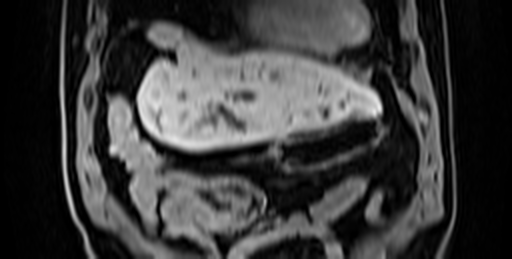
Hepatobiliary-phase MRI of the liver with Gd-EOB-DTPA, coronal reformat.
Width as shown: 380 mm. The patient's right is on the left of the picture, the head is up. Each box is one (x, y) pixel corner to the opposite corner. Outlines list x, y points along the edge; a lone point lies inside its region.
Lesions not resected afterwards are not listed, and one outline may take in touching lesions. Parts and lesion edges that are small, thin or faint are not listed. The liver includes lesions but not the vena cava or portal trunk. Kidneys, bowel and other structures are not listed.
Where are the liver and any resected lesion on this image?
The liver lies at outline 155,24 184,28 180,40 202,40 221,57 250,49 307,49 307,57 321,57 325,65 339,65 343,73 364,81 383,112 349,116 333,128 295,128 287,136 296,141 248,145 214,157 165,149 138,120 134,99 156,57 178,63 176,49 157,44 150,35.
This slice passes through no resected lesion.